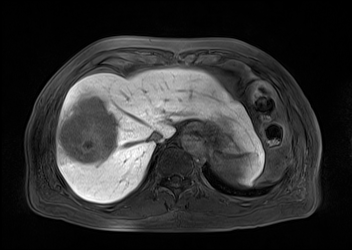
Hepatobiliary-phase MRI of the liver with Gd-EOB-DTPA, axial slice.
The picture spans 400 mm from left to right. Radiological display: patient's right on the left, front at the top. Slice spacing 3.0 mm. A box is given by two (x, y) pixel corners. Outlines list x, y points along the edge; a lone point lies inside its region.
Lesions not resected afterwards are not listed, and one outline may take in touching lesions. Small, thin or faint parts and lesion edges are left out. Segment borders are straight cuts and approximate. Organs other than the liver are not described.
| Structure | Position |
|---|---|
| segment I (caudate lobe) | outline (162, 122) (170, 124) (175, 129) (175, 131) (171, 136) (165, 138) (162, 142) (159, 142) (158, 140) (160, 140) (163, 136) (160, 132) (155, 129) (155, 127) |
| segment II (left lateral section, superior) | outline (188, 70) (201, 71) (212, 77) (229, 97) (246, 112) (264, 152) (262, 169) (251, 186) (241, 183) (233, 173) (229, 165) (229, 155) (223, 145) (225, 130) (214, 120) (191, 117) (167, 122) |
| segment IV (left medial section) | outline (164, 69) (183, 69) (187, 71) (166, 122) (162, 121) (154, 128) (76, 84) (80, 80) (99, 73) (110, 73) (127, 79) (145, 71) |
| segment VII (right posterior section, superior) | outline (145, 140) (147, 142) (153, 141) (155, 145) (140, 181) (124, 196) (113, 201) (92, 201) (77, 194) (63, 176) (57, 163) |
| segment VIII (right anterior section, superior) | outline (75, 84) (154, 129) (144, 140) (57, 162) (57, 124) (65, 98) (69, 90) |
| liver lesion | outline (86, 94) (92, 94) (105, 100) (117, 122) (117, 148) (106, 160) (96, 163) (79, 163) (73, 161) (58, 140) (61, 120) (70, 111) (75, 100); located in segment VIII, extending into segment VII; measuring 81 mm on this slice; hypointense relative to the liver |